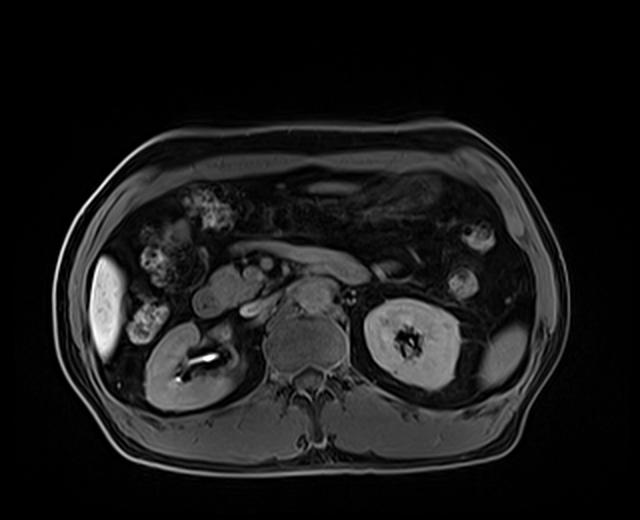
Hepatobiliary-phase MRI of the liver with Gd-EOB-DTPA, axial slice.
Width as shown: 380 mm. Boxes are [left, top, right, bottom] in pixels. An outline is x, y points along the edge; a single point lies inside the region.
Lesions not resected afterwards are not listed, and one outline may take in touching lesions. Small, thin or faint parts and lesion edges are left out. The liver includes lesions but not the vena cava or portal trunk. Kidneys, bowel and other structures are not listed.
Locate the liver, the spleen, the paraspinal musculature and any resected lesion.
The liver occupies [90, 256, 125, 359]. The spleen is seen at [482, 330, 523, 381]. The right paraspinal musculature lies at [154, 398, 307, 459]. The left paraspinal musculature occupies [318, 390, 491, 455].
No lesion that was later resected is cut by this slice.